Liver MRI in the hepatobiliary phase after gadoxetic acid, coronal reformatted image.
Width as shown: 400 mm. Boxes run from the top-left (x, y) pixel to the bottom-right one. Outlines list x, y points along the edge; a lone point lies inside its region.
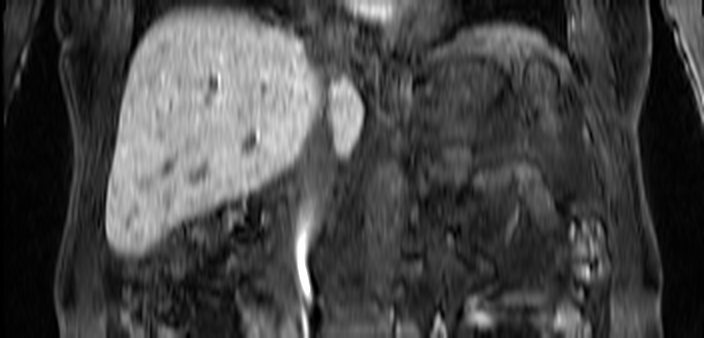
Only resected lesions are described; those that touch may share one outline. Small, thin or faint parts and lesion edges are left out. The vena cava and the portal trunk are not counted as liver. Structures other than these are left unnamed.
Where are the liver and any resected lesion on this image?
Liver: outline 181,5 228,5 288,32 301,43 317,93 322,95 333,79 348,79 361,101 363,120 349,157 338,157 332,133 317,120 301,138 301,157 291,157 264,184 182,216 143,252 118,252 108,236 106,202 128,75 150,27.
This slice passes through no resected lesion.